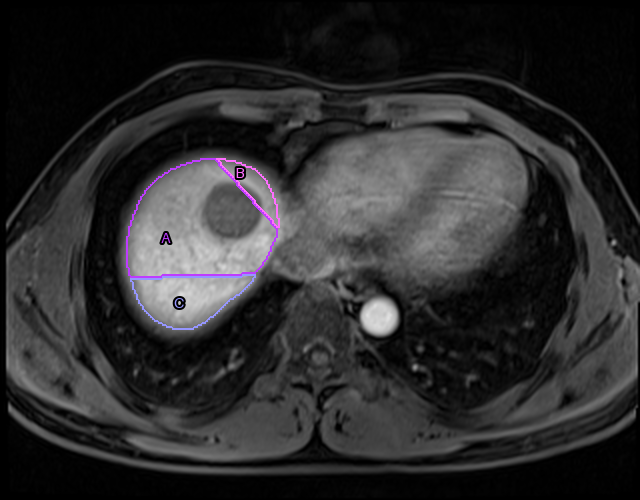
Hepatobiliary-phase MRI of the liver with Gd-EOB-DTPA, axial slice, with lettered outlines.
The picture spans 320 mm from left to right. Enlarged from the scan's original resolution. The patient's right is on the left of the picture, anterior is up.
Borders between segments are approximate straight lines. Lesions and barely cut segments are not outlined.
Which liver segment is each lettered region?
A: segment VIII (right anterior section, superior)
B: segment IV (left medial section)
C: segment VII (right posterior section, superior)